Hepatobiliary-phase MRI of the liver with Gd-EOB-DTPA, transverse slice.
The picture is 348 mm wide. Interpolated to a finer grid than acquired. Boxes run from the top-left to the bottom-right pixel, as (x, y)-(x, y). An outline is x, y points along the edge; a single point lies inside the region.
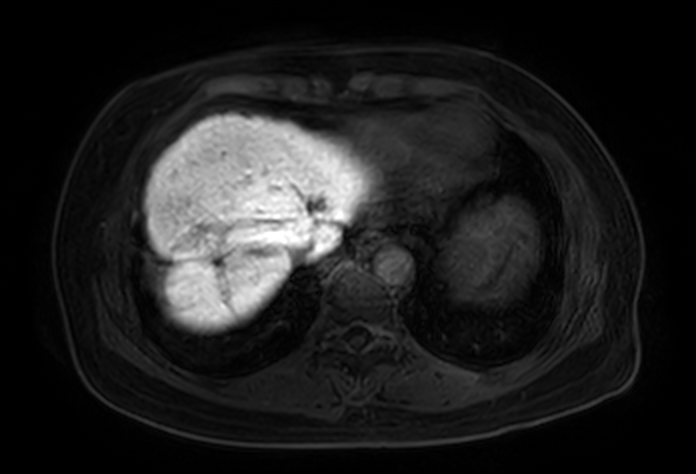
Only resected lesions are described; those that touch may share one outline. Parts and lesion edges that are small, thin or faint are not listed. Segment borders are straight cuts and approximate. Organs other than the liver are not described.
S1 lies at outline (322, 222) (326, 224) (335, 224) (339, 228) (339, 239) (337, 243) (319, 259) (315, 261) (306, 261) (304, 259) (304, 254) (314, 247) (314, 244) (308, 237) (308, 232) (316, 224) (321, 224). S2: outline (310, 136) (341, 146) (369, 176) (363, 199) (345, 221) (322, 221) (310, 227). S4 lies at outline (218, 116) (287, 122) (309, 134) (311, 229) (307, 233) (285, 221) (148, 191) (160, 160) (192, 128). S7 lies at outline (168, 250) (287, 252) (289, 267) (273, 291) (249, 315) (219, 329) (194, 329) (170, 317) (166, 309) (164, 282) (174, 265) (174, 256). S8 is seen at outline (148, 192) (285, 222) (305, 232) (307, 237) (289, 251) (164, 251) (150, 235).